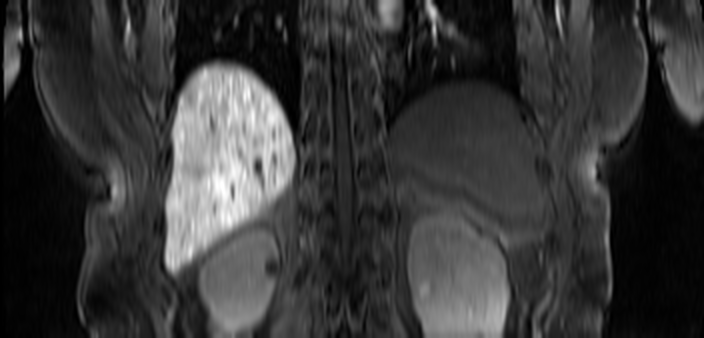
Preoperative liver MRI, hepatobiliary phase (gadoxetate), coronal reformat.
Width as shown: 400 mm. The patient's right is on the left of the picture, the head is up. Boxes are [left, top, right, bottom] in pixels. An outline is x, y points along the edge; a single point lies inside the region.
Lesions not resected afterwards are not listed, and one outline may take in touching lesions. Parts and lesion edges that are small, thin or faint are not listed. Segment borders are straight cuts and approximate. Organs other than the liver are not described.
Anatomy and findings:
- S6: outline 175,163 293,164 293,183 262,216 235,226 228,237 213,242 190,263 183,263 181,273 171,279 164,267 164,202
- S7: outline 209,58 230,58 233,63 246,63 275,91 291,128 294,163 176,162 172,133 178,96 192,70
No resected lesion lies on this slice.